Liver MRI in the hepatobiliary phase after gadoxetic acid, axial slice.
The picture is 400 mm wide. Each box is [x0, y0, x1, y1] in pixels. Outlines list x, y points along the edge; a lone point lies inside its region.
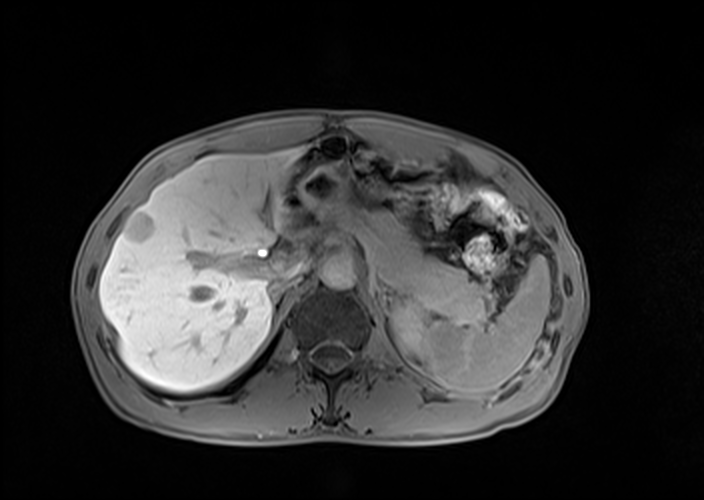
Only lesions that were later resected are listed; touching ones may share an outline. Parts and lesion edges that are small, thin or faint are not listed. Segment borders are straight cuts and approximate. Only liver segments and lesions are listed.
Couinaud segment III lies at (279, 163). Couinaud segment IV: (231, 189). Couinaud segment V: (169, 246). Couinaud segment VI lies at (184, 341). The focal liver lesion occupies [124, 210, 155, 245], located in Couinaud segment V, longest diameter 21 mm here, darker than the surrounding parenchyma.